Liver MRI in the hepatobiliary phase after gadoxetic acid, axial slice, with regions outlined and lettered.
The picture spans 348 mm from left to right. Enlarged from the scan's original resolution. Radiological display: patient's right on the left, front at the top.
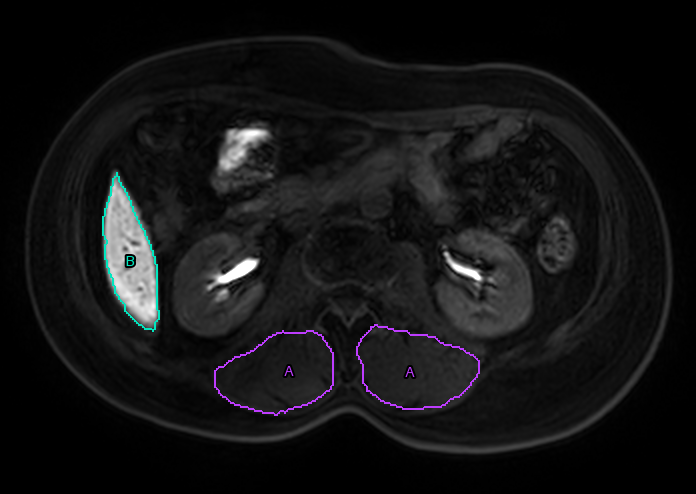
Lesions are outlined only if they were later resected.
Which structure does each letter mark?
A: back muscle group (paraspinal)
B: liver